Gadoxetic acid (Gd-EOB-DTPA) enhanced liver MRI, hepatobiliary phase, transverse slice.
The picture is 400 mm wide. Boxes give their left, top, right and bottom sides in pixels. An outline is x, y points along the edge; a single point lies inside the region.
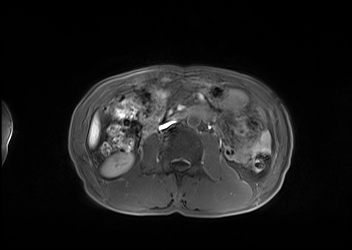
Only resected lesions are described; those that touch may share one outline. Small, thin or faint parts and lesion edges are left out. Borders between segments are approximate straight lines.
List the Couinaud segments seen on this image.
Segment VI.
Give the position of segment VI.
Outline (93, 119) (100, 124) (100, 134) (96, 145) (94, 147) (90, 147) (88, 145) (88, 137).